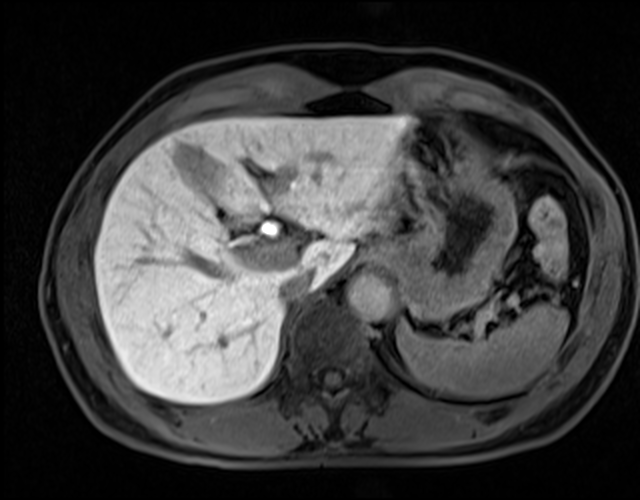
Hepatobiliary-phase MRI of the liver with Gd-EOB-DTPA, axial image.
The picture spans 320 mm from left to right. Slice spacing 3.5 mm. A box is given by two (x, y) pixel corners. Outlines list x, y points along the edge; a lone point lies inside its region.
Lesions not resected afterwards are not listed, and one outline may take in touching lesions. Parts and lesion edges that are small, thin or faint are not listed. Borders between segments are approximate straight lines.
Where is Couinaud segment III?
Outline (274, 114) (415, 116) (415, 125) (403, 140) (401, 167) (387, 207) (377, 225) (361, 239) (342, 241) (314, 235) (278, 211) (278, 164) (274, 161) (270, 121).
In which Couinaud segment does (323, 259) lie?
Couinaud segment I.
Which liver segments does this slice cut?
Couinaud segments I, III, IV, V and VI.
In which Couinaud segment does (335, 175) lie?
Couinaud segment III.
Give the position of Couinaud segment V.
Outline (154, 142) (175, 158) (177, 171) (196, 194) (217, 204) (215, 219) (231, 232) (241, 261) (260, 272) (279, 270) (283, 279) (277, 287) (94, 273) (94, 246) (116, 184) (132, 160).